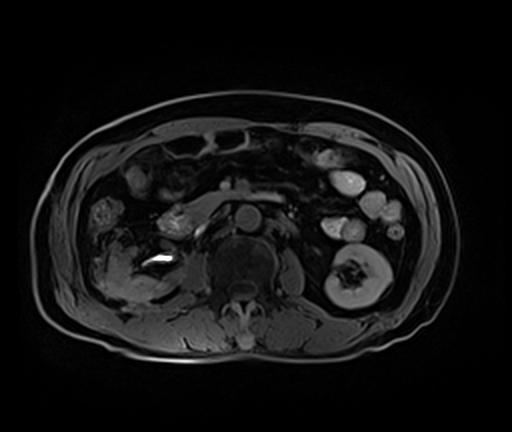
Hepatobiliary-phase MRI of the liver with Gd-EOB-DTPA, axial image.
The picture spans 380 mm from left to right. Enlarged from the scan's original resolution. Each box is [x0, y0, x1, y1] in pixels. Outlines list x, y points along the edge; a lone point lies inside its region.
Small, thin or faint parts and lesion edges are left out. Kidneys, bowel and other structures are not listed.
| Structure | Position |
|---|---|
| right paraspinal muscle group (erector spinae) | [124, 306, 237, 351] |
| left paraspinal muscle group (erector spinae) | [252, 308, 359, 351] |